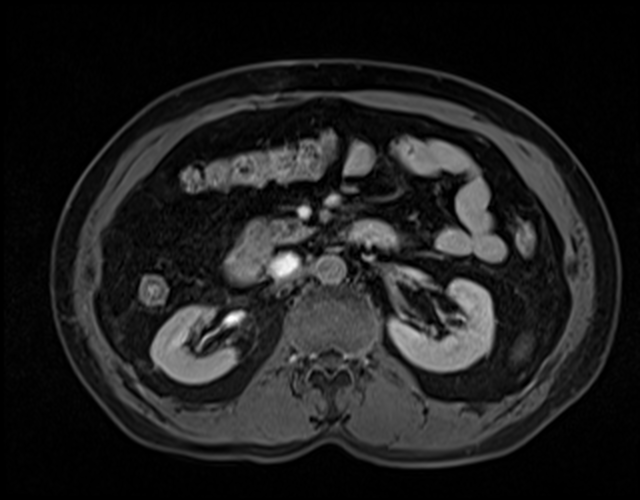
Gadoxetic acid (Gd-EOB-DTPA) enhanced liver MRI, hepatobiliary phase, axial slice.
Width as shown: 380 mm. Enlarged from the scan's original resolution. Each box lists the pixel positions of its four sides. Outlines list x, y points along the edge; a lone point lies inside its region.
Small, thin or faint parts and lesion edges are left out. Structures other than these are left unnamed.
Right back muscle group (paraspinal): outline (278, 374) (285, 376) (294, 394) (313, 388) (325, 400) (323, 417) (309, 418) (315, 427) (305, 439) (277, 443) (204, 441) (174, 421) (182, 410) (229, 408) (273, 382). The left back muscle group (paraspinal) occupies outline (374, 380) (423, 406) (424, 416) (430, 410) (475, 412) (478, 418) (487, 420) (487, 425) (447, 449) (396, 449) (389, 443) (360, 441) (346, 425) (350, 414) (340, 417) (334, 400) (340, 390) (361, 392).